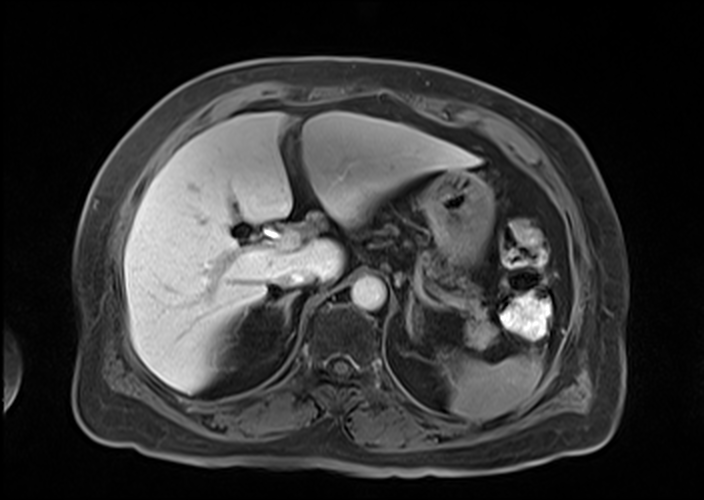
Liver MRI in the hepatobiliary phase after gadoxetic acid, axial slice.
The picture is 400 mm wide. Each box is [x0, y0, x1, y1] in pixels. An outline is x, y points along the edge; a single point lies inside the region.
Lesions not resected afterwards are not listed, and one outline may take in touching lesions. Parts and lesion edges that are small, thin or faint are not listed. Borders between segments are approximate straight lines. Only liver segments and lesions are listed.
Segment I is seen at (323, 258). Segment III lies at (353, 159). Segment IV is seen at (245, 152). Segment V lies at (180, 233). Segment VI lies at (173, 325).